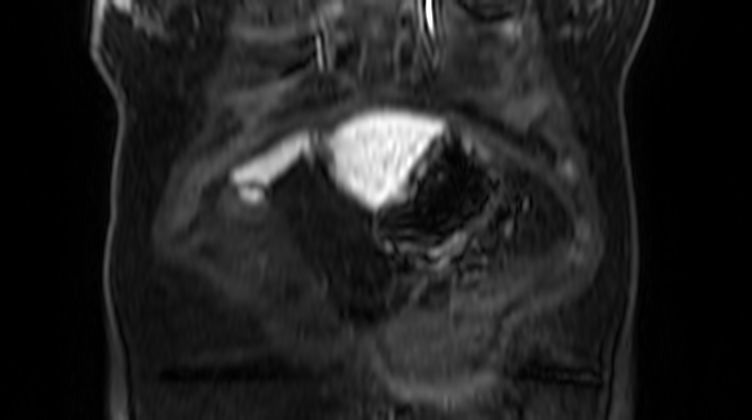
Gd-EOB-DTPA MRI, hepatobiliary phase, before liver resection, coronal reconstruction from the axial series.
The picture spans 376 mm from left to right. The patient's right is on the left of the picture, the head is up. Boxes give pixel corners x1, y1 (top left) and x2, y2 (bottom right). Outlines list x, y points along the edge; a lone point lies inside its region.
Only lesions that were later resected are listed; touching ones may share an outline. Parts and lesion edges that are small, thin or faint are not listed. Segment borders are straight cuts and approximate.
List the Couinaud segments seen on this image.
Segments 2, 3 and 4.
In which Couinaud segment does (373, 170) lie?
Segment 3.